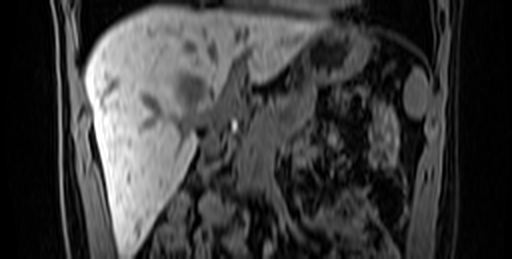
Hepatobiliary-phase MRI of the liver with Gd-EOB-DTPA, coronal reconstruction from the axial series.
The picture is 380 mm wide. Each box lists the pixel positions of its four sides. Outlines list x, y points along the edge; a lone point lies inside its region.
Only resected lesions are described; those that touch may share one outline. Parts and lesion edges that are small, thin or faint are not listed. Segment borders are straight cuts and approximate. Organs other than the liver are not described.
S2 is seen at left=240, top=8, right=329, bottom=60. S3 lies at left=248, top=61, right=287, bottom=84. S4: outline (208, 8) (239, 8) (243, 25) (243, 55) (233, 61) (218, 92) (214, 87) (214, 57) (208, 35) (210, 25) (206, 19). S5 lies at left=94, top=109, right=199, bottom=258. S8 occupies left=86, top=0, right=215, bottom=109. Hepatic lesion: left=166, top=77, right=205, bottom=108, lying in S8, 31 mm across on this slice, darker than the surrounding parenchyma.